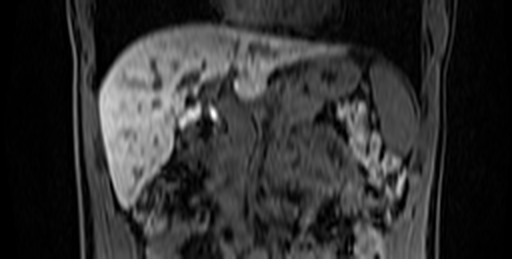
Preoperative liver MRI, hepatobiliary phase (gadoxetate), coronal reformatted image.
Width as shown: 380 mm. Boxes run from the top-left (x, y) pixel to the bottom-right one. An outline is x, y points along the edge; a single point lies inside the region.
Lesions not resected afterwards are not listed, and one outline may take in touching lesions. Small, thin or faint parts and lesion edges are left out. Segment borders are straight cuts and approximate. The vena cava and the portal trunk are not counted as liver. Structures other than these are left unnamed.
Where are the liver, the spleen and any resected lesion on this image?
The liver occupies outline 171,24 220,24 236,32 256,32 280,40 341,45 345,51 342,56 304,56 276,64 254,100 241,100 236,95 235,68 189,88 175,118 167,160 145,179 135,201 122,205 102,136 102,86 124,49 141,36. Spleen: outline 372,65 389,65 403,78 403,87 411,106 411,116 417,122 417,128 413,128 409,134 406,153 399,153 397,149 391,149 386,144 382,128 382,110 372,83.
No resected lesion lies on this slice.